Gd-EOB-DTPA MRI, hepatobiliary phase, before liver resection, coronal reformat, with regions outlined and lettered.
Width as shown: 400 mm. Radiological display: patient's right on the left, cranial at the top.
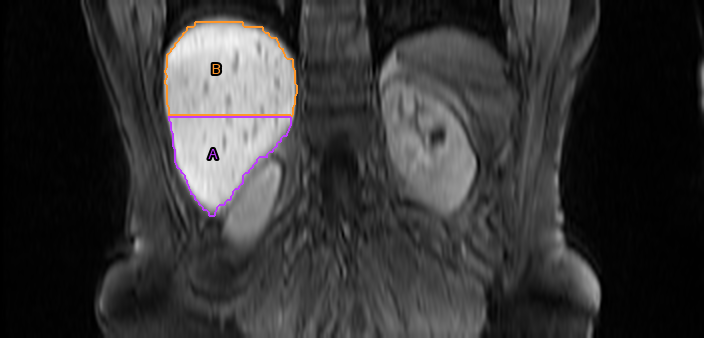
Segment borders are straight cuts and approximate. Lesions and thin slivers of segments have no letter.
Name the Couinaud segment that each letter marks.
A: segment VI
B: segment VII